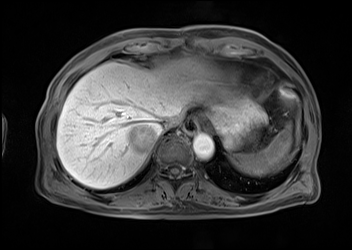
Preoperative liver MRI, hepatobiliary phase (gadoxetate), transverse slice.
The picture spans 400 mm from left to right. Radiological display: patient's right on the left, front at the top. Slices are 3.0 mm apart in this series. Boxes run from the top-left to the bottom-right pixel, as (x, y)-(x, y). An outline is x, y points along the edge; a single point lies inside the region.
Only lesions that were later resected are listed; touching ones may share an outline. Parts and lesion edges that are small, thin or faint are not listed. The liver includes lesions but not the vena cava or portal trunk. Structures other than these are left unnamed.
The liver lies at outline (183, 58) (206, 63) (234, 92) (255, 101) (265, 111) (268, 121) (256, 123) (227, 149) (209, 119) (209, 107) (190, 103) (173, 118) (158, 123) (161, 129) (153, 145) (143, 154) (138, 168) (125, 179) (104, 188) (76, 180) (63, 166) (54, 139) (62, 105) (76, 82) (105, 62) (121, 63) (145, 73). Spleen: outline (285, 130) (289, 130) (289, 133) (291, 134) (291, 143) (289, 144) (288, 150) (284, 153) (279, 162) (269, 170) (259, 174) (243, 166) (237, 159) (238, 155) (249, 155) (250, 153) (263, 151) (272, 143) (278, 134). The hepatic lesion is seen at outline (140, 124) (148, 124) (155, 131) (154, 143) (146, 153) (133, 150) (131, 143) (127, 138) (127, 134) (130, 129), measuring 35 mm on this slice, hypointense relative to the liver.